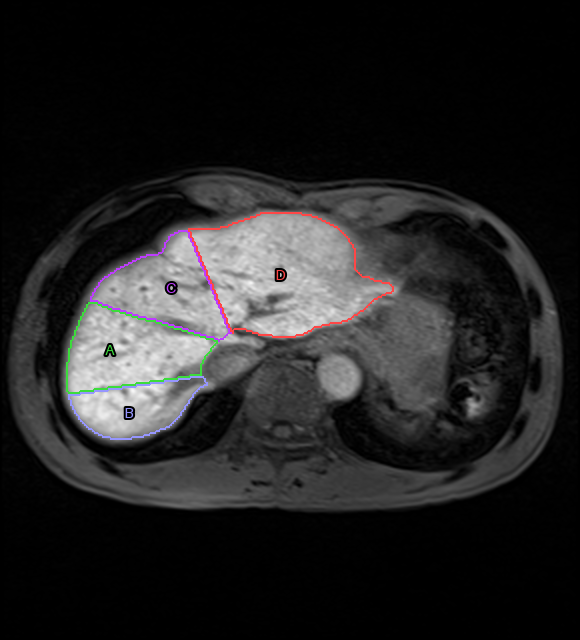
Liver MRI in the hepatobiliary phase after gadoxetic acid, axial image, with lettered outlines.
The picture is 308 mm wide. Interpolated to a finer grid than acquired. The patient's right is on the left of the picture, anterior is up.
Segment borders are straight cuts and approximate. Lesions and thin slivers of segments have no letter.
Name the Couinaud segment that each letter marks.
A: segment 8
B: segment 7
C: segment 4
D: segment 2